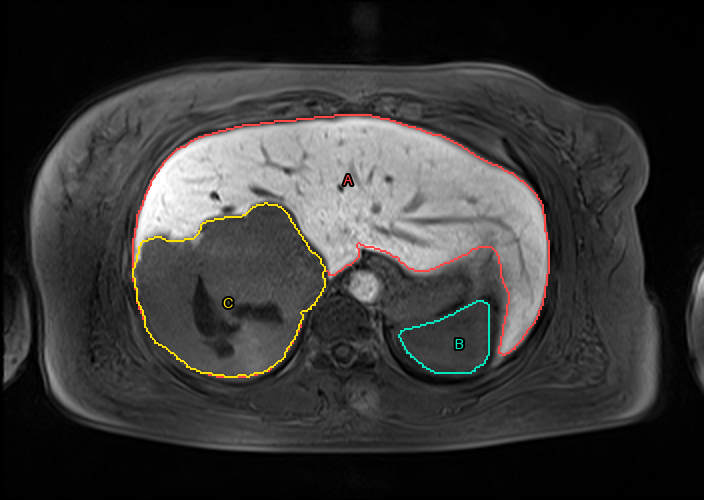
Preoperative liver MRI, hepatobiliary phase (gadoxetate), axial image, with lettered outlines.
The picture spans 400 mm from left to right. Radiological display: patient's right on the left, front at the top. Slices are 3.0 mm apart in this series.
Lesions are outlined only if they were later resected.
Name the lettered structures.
A: liver
B: spleen
C: liver lesion (later resected)